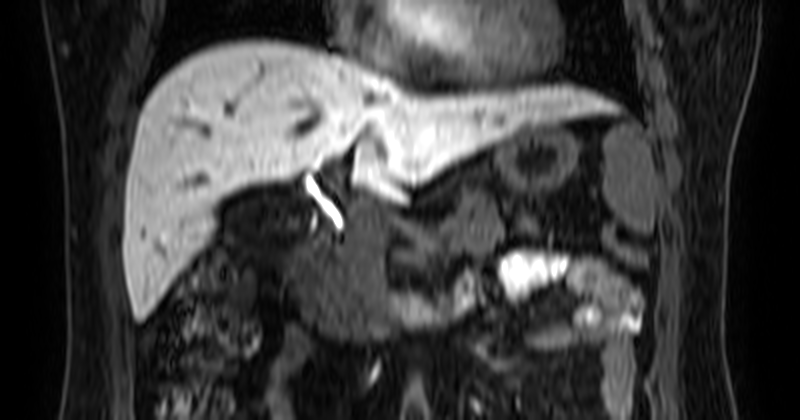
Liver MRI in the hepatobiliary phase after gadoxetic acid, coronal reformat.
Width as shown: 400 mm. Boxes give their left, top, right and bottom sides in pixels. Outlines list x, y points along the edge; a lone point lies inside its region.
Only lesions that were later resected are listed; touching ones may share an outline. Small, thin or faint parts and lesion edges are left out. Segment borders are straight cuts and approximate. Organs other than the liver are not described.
Segment 1 is seen at (371, 171). Segment 2: (399, 121). Segment 3 is seen at (412, 165). Segment 4 is seen at (345, 95). Segment 5 lies at (169, 212). Segment 8 lies at (245, 103).